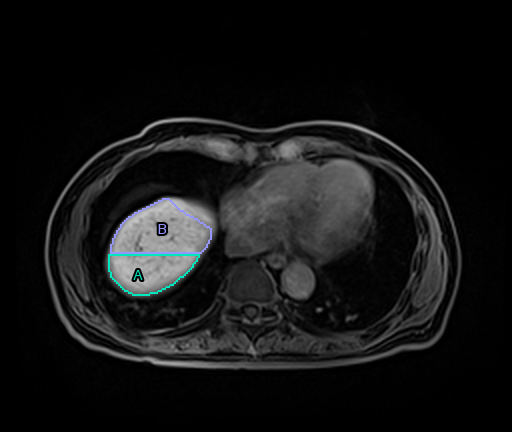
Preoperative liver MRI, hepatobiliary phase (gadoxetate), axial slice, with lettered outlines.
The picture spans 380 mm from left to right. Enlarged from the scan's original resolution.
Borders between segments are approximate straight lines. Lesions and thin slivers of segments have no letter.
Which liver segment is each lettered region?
A: S7
B: S8